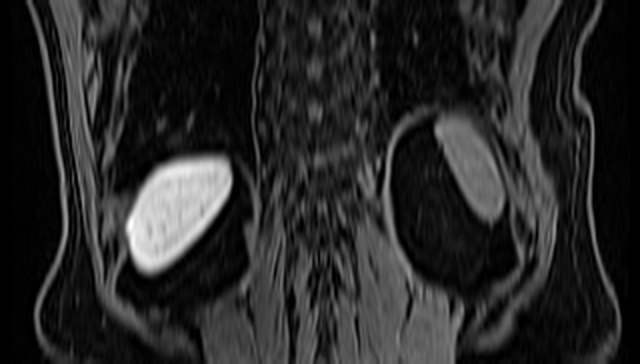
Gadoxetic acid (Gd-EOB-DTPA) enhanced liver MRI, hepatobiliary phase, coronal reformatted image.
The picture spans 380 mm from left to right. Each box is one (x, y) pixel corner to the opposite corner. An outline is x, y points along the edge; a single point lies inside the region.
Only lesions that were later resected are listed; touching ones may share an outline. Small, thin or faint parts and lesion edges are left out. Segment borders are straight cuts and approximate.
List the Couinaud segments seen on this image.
Segments VI and VII.
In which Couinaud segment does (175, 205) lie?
Segment VI.
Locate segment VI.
Outline 163,166 230,167 231,190 213,213 203,236 196,237 176,262 164,272 137,272 132,266 136,259 126,223 138,200 138,188.
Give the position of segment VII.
Outline 197,157 226,157 227,160 224,166 165,166 164,165 165,162 194,162.